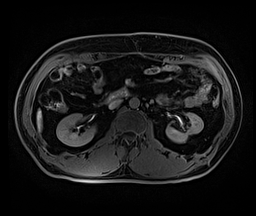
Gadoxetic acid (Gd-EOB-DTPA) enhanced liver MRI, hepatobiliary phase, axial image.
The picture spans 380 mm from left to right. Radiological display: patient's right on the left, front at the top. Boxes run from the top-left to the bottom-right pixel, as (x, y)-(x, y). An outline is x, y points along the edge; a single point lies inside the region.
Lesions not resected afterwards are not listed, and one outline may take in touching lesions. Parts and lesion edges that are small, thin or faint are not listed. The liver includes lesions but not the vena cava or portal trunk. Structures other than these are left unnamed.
Located structures:
- Liver: (37, 111)-(40, 129)
- Right paraspinal muscle group (erector spinae): (65, 144)-(126, 174)
- Left paraspinal muscle group (erector spinae): (130, 145)-(187, 176)